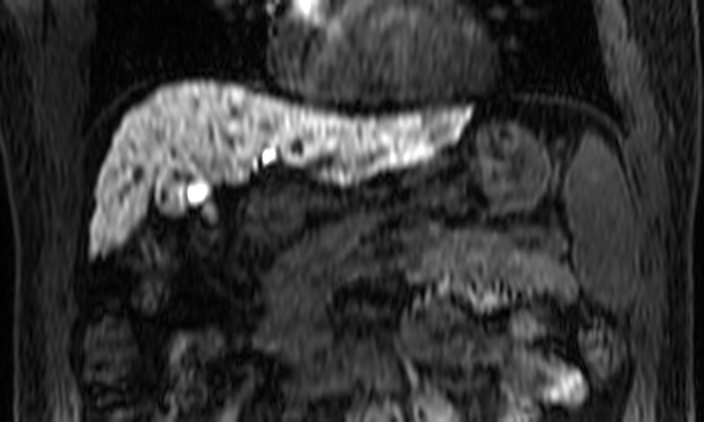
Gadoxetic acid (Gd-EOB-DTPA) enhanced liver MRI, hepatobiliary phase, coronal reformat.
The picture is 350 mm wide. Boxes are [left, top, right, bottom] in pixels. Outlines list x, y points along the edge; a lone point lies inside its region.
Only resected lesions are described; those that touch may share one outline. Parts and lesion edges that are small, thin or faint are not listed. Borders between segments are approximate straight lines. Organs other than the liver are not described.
Segment II is seen at outline 293,108 321,109 337,117 388,117 390,113 473,115 467,117 456,140 438,144 430,156 412,164 324,164 323,160 305,160 299,144 284,151 284,133. Segment III: outline 324,165 389,165 389,167 376,168 374,172 370,172 362,180 355,180 352,184 341,184 338,180 331,180 324,175 326,171. Segment IV occupies outline 197,80 234,80 246,92 258,92 260,96 293,105 283,133 283,151 260,152 249,165 242,184 207,176 198,168 198,161 206,157 202,155 204,141 198,123 202,109 196,103. Segment V: outline 98,185 147,185 147,199 141,215 120,240 111,240 103,248 92,248 90,230. Segment VIII lies at outline 177,80 194,80 197,85 195,103 201,109 197,123 203,141 201,155 205,159 197,161 197,168 158,172 148,184 98,184 102,165 124,117 145,104 163,84 175,84.
No lesion that was later resected is cut by this slice.